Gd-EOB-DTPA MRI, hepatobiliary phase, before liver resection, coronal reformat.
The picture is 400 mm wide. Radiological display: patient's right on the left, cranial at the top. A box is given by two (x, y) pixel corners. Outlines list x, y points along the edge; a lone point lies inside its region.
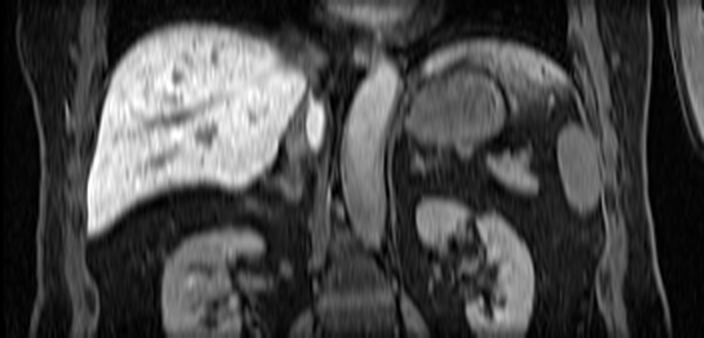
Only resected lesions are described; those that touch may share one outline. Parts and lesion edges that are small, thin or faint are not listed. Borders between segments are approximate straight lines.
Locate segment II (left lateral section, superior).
(446, 55).
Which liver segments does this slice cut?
Segments I, II, V and VIII.
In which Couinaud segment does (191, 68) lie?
Segment VIII (right anterior section, superior).